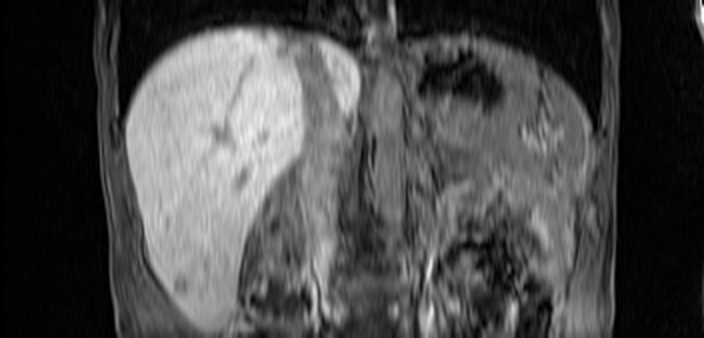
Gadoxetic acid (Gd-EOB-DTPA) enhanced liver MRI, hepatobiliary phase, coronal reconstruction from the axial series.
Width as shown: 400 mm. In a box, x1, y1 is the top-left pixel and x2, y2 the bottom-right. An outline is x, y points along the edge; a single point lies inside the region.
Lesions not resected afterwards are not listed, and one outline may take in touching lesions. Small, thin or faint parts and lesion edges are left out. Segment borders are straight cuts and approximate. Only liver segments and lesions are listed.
{"Couinaud segment I": "outline 327,37 338,42 341,48 347,48 357,64 361,93 357,96 356,115 341,115 334,104 330,75 324,67 326,59 318,46", "Couinaud segment V": "outline 126,132 303,132 301,151 279,165 281,172 247,223 237,304 225,318 226,332 201,332 192,326 150,267", "Couinaud segment VIII": "outline 237,21 246,26 274,26 281,33 281,46 291,48 303,101 297,117 301,131 126,131 126,112 134,91 162,48 169,42 180,42 191,32 200,32 203,26 235,26"}